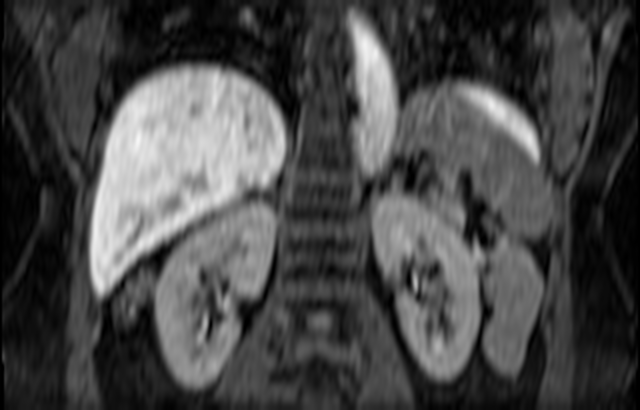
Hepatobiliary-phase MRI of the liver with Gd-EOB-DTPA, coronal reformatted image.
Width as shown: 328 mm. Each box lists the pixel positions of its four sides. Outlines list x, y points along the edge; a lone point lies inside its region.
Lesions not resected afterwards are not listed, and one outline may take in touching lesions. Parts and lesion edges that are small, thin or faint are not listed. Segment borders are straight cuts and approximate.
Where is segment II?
Outline (461, 89) (498, 89) (505, 103) (514, 103) (523, 116) (529, 117) (540, 157) (532, 156) (530, 149) (523, 149) (520, 142) (515, 142) (502, 122) (491, 122) (482, 108) (474, 107) (470, 95) (460, 94).
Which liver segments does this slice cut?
Segments II, VI and VII.
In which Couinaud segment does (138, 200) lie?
Segment VI.
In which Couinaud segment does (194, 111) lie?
Segment VII.